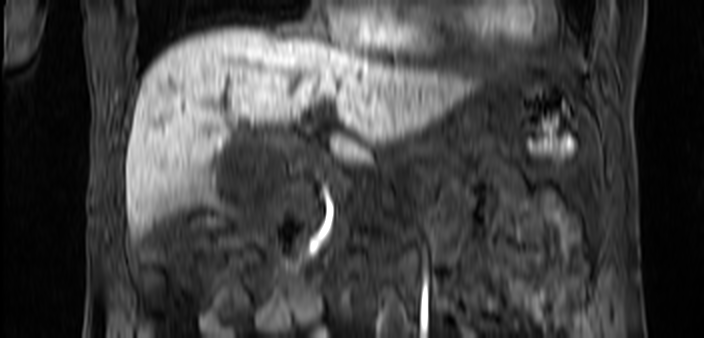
Hepatobiliary-phase MRI of the liver with Gd-EOB-DTPA, coronal reformat.
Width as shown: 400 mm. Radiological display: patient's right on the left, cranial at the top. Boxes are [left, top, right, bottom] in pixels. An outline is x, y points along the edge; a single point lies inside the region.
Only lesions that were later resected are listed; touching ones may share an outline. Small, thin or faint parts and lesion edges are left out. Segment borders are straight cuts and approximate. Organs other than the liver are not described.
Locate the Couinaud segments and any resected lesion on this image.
Segment I is seen at outline 335,132 352,132 357,138 359,146 367,149 369,157 373,159 373,162 347,163 346,159 344,157 340,157 340,154 335,152 332,146 332,138. Segment II is seen at outline 338,53 350,53 353,58 364,58 367,63 384,63 387,69 438,69 441,74 466,74 477,83 440,115 337,116 334,101 328,96 336,77. Segment III lies at outline 339,116 430,116 431,120 416,131 393,136 390,142 363,142 360,136 342,125. Segment IV occupies outline 298,37 303,42 320,42 323,48 331,48 337,53 335,77 327,99 317,99 302,115 294,115 296,70 300,61. Segment V is seen at outline 132,132 254,132 265,143 285,149 287,199 282,205 253,210 250,216 239,216 228,205 193,200 182,210 148,216 148,226 131,231 126,159. Segment VIII: outline 217,26 262,26 265,32 274,32 277,37 297,37 299,61 295,70 291,120 247,120 235,131 132,131 136,101 156,59 195,32 214,32. Lesion: outline 233,132 254,132 257,137 262,137 273,149 283,170 279,175 281,199 274,205 257,205 250,216 239,216 232,205 216,199 216,165, in segment V, longest diameter 49 mm here, darker than the surrounding parenchyma.